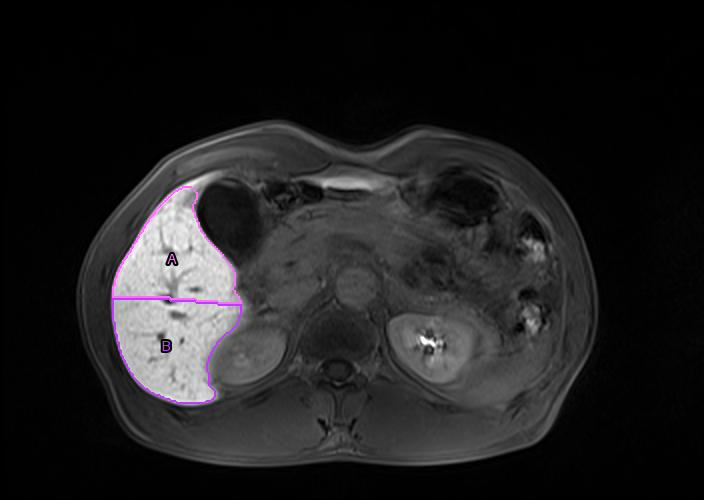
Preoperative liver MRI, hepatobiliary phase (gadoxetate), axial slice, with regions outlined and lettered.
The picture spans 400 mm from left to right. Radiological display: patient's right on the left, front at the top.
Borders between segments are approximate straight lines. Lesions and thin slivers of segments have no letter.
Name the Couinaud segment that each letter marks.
A: segment V
B: segment VI